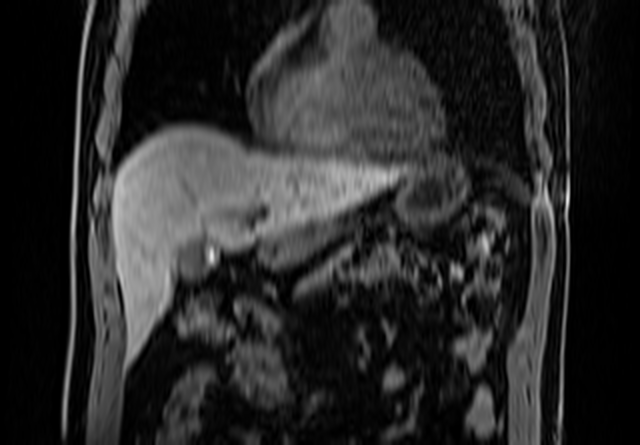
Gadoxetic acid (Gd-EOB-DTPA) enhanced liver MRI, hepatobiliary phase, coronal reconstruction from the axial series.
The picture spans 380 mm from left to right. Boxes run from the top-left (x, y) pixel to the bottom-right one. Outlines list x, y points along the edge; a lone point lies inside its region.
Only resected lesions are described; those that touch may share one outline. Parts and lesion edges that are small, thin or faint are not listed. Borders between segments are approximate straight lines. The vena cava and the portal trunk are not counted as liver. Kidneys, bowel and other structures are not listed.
{"liver": "outline 171,126 210,126 247,152 267,157 338,157 341,162 403,170 390,186 373,191 339,216 303,221 274,237 256,232 246,247 217,247 206,237 185,242 169,269 163,312 145,342 127,358 126,309 112,221 114,188 122,163 136,147"}
No lesion that was later resected is cut by this slice.